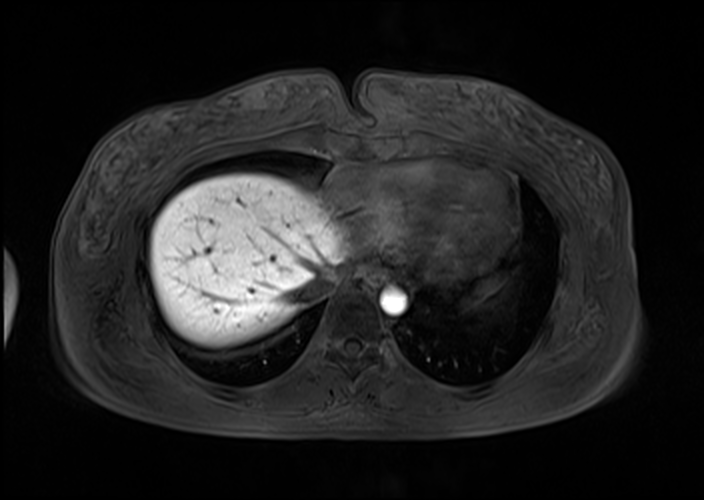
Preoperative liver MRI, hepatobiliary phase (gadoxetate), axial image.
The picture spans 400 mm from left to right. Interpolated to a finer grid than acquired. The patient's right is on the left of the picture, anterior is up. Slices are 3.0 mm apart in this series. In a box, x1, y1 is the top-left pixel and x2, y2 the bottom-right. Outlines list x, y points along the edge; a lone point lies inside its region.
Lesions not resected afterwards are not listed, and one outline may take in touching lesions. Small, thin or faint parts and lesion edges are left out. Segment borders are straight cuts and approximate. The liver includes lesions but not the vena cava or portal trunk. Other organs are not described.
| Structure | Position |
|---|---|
| liver | outline 232,174 273,174 309,194 329,212 334,222 347,230 347,251 341,263 318,263 311,268 315,279 293,290 293,297 297,298 301,309 279,327 243,345 206,347 180,335 158,303 150,275 150,234 156,216 182,190 202,180 213,180 214,176 |
This slice passes through no resected lesion.